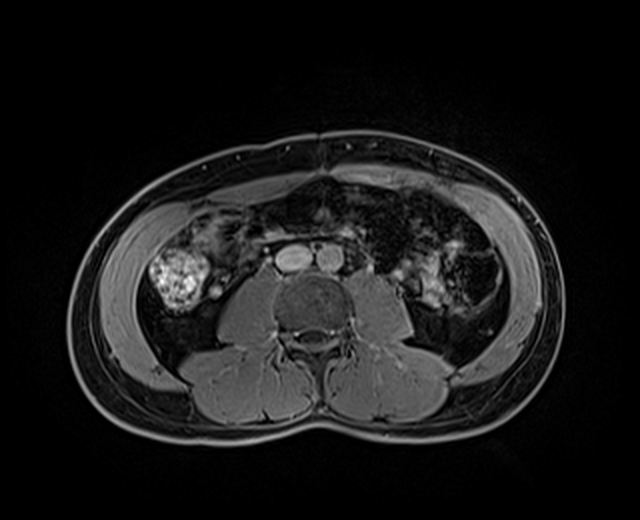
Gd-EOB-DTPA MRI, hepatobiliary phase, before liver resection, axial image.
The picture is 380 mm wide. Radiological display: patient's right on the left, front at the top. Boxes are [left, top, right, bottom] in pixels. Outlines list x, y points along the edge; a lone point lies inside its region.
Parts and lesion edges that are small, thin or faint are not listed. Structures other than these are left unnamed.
{"right paraspinal musculature": "outline 242,364 271,366 274,370 278,366 293,366 301,370 309,380 309,387 305,390 309,405 287,417 274,419 266,415 251,423 208,417 194,401 194,386 226,368 237,368", "left paraspinal musculature": "outline 362,358 385,362 404,372 445,380 445,395 441,403 423,415 405,419 394,419 391,413 360,417 340,411 334,405 336,392 332,389 332,372 340,364"}